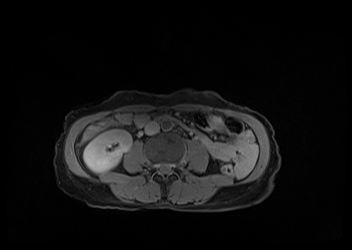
Gd-EOB-DTPA MRI, hepatobiliary phase, before liver resection, axial slice.
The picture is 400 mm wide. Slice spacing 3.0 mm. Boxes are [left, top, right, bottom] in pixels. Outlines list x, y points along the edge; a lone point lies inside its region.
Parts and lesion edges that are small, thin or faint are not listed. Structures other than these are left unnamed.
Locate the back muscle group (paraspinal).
The right back muscle group (paraspinal) lies at [110, 179, 159, 203]. The left back muscle group (paraspinal) is seen at [167, 177, 216, 204].